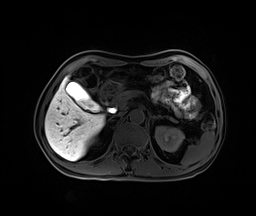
Liver MRI in the hepatobiliary phase after gadoxetic acid, axial image.
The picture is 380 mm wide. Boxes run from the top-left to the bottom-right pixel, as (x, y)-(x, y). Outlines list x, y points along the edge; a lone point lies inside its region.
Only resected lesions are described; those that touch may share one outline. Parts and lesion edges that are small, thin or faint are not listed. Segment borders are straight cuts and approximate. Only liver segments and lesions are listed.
Located structures:
- Couinaud segment V: outline (62, 82) (64, 83) (64, 91) (80, 109) (89, 114) (102, 115) (103, 120) (45, 123) (45, 118) (50, 103) (54, 95) (59, 89)
- Couinaud segment VI: (45, 121)-(103, 160)